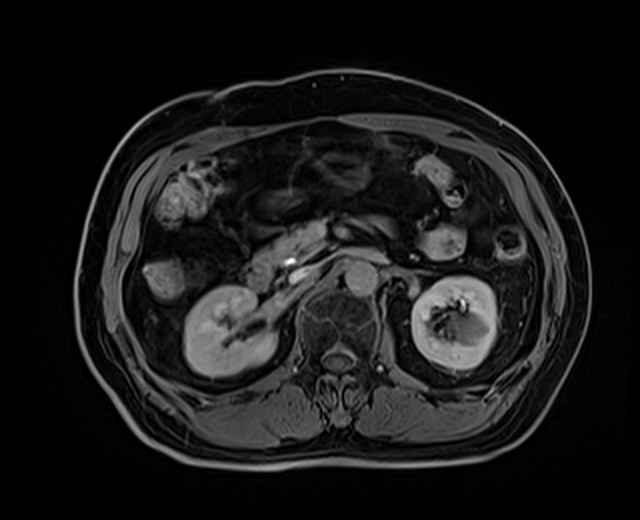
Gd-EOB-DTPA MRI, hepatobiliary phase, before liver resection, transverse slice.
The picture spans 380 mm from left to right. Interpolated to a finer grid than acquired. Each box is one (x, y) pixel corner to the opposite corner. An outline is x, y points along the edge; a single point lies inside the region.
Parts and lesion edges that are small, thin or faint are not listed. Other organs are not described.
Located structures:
- Right paraspinal muscle group (erector spinae): outline 290,386 301,388 308,396 329,388 337,396 337,403 325,414 325,427 313,437 284,437 279,445 265,447 238,445 208,431 198,419 200,412 265,402
- Left paraspinal muscle group (erector spinae): outline 378,386 413,392 430,404 483,402 487,413 475,427 437,439 364,433 356,427 360,414 346,403 346,392 350,388 363,388 373,400